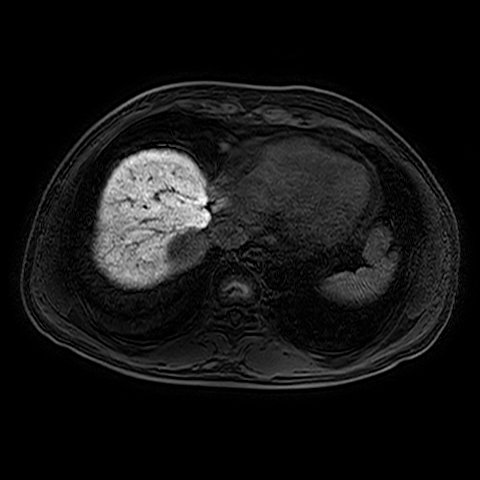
Hepatobiliary-phase MRI of the liver with Gd-EOB-DTPA, axial slice.
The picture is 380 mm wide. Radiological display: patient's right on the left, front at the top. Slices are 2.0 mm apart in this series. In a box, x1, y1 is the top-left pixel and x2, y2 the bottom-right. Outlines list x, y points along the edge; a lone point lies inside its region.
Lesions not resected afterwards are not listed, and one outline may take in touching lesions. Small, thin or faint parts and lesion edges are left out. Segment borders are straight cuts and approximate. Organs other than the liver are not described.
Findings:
- Couinaud segment IV: outline 152,150 172,151 184,155 196,166 204,181 206,201 203,207 208,217 129,159
- Couinaud segment VII: outline 205,229 208,244 201,259 193,267 165,273 148,284 140,286 122,284 108,274 100,261 99,248
- Couinaud segment VIII: outline 128,159 205,215 208,218 205,228 98,247 97,220 104,190 114,171
- Lesion: outline 189,229 195,229 204,236 205,251 201,259 193,267 173,270 169,266 167,248 176,236 183,234; lying in Couinaud segment VII; measuring 38 mm on this slice; hypointense relative to the liver